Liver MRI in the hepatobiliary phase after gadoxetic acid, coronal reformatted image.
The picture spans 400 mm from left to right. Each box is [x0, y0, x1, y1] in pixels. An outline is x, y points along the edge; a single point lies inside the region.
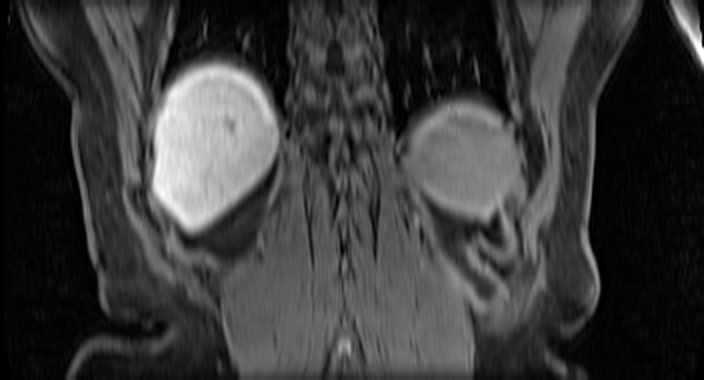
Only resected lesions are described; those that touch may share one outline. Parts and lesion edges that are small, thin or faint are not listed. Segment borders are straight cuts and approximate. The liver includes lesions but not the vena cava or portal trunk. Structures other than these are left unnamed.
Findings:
- Liver: outline 189,63 226,63 229,69 241,69 275,106 277,128 273,156 263,178 244,200 202,231 185,231 154,193 156,143 152,133 158,130 154,122 178,83 178,75 188,72
- Spleen: outline 453,116 472,116 480,121 503,143 511,159 503,188 489,209 479,215 447,205 426,188 422,167 426,143 420,138 431,127 444,127